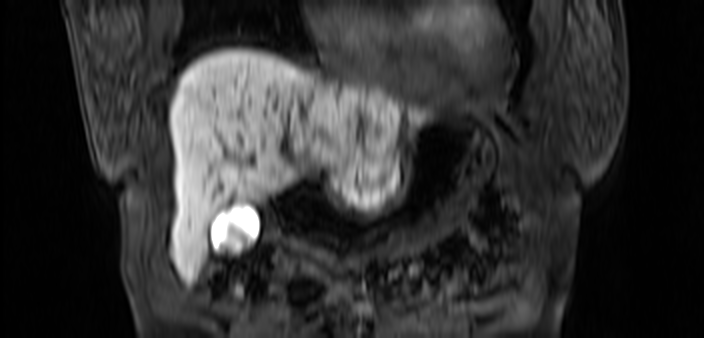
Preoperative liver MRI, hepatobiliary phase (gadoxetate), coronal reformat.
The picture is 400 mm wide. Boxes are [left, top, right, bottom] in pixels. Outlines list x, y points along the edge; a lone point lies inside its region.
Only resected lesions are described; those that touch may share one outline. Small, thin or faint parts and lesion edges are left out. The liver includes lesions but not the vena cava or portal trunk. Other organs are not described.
Liver: outline 222,48 267,48 309,74 328,74 408,100 429,120 411,133 410,142 399,143 401,183 380,210 347,210 322,173 299,173 296,184 269,189 262,200 219,200 207,223 209,257 186,289 170,252 176,209 170,107 176,80 188,64. The focal liver lesion is seen at [286, 85, 423, 210], longest diameter 84 mm here.